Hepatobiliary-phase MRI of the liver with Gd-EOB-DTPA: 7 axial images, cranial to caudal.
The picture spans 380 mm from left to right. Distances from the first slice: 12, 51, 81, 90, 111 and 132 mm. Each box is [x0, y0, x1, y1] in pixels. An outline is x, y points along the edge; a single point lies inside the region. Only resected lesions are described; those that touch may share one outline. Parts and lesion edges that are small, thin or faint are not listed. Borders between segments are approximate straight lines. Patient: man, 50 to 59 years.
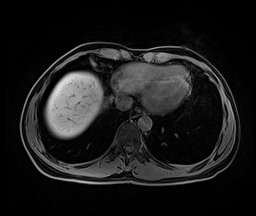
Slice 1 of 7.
Cuts Couinaud segments IV, VII and VIII.
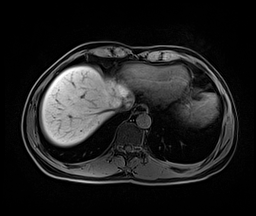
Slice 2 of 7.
Cuts Couinaud segments II, IV, VII and VIII.
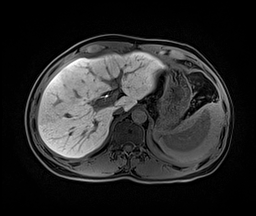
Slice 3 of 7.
Cuts Couinaud segments I, III, IV, V and VI.
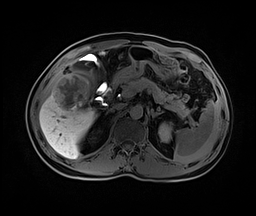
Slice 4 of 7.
Cuts Couinaud segments V and VI. Lesion at [52, 75, 90, 110], lying in Couinaud segment V, measuring 59 mm on this slice.
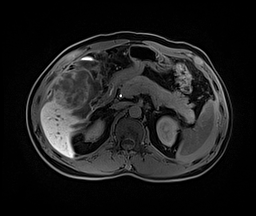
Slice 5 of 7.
Cuts Couinaud segments V and VI. Lesion at [53, 70, 88, 109], in Couinaud segment V, 62 mm across on this slice.
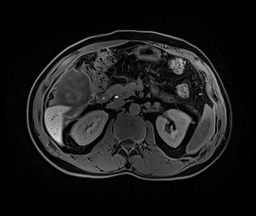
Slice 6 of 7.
Cuts Couinaud segments V and VI. Lesion at [49, 70, 91, 106], in Couinaud segment V, measuring 70 mm on this slice, hypointense to the surrounding liver.
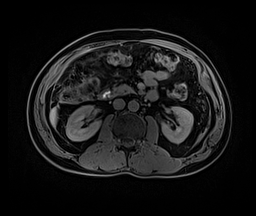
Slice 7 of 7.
Cuts the liver.
Impression: lesion in Couinaud segment V, up to 73 mm across; later resected. Histology of the resected specimen: hepatocellular carcinoma. Pathology of the surrounding liver: hepatitis.